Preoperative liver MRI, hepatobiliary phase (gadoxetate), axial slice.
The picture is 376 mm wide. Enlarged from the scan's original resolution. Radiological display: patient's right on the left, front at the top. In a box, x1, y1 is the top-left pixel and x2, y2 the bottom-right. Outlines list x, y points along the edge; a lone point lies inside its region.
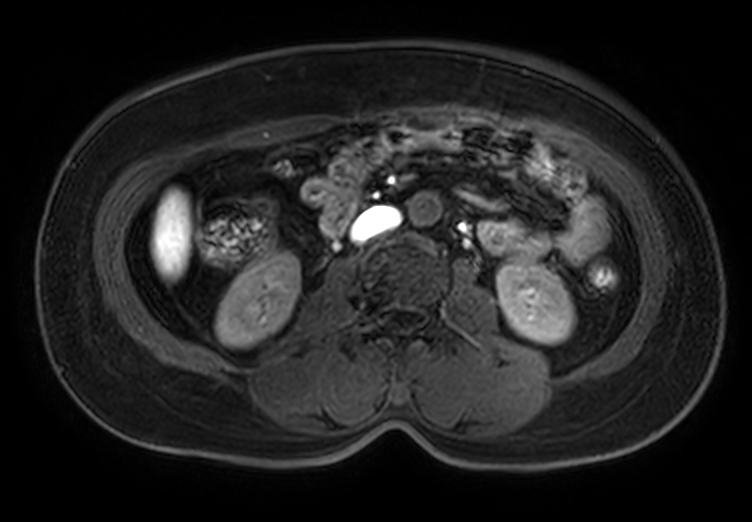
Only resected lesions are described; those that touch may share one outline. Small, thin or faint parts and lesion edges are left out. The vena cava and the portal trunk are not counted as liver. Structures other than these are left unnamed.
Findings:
- Liver: x1=154 y1=192 x2=189 y2=275
No lesion that was later resected is cut by this slice.